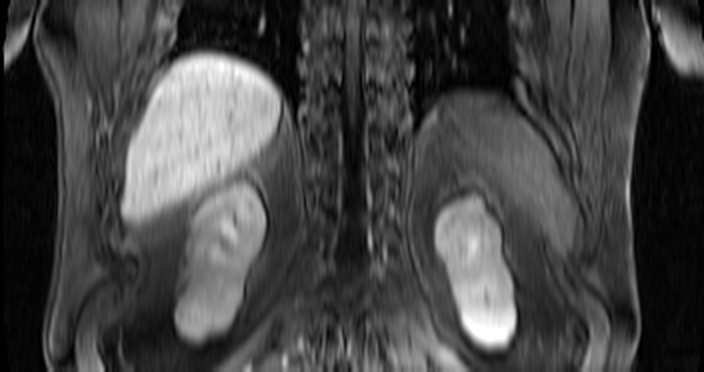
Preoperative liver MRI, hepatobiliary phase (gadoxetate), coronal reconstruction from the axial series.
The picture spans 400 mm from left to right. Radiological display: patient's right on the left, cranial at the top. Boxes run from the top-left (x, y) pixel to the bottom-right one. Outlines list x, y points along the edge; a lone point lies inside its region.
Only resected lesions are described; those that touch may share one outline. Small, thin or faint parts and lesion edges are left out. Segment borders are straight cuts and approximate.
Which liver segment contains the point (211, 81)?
Segment VII (right posterior section, superior).
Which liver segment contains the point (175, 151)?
Segment VI (right posterior section, inferior).
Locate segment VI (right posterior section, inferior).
Outline 145,110 280,110 281,114 275,123 275,138 269,138 244,168 205,179 184,202 175,202 148,220 125,220 120,204 128,146.
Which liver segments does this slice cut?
Segments VI and VII.